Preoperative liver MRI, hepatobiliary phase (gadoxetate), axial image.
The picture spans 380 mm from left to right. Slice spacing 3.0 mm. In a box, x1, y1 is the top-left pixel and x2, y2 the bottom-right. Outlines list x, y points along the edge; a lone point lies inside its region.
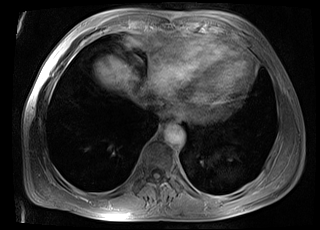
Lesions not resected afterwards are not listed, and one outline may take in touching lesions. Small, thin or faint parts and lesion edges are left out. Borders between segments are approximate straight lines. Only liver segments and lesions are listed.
{"S4": "outline 116,59 119,61 121,61 130,69 130,70 135,77 133,84 130,84 129,81 125,77 117,63", "S8": "outline 108,58 115,59 122,74 130,85 128,91 108,88 100,80 96,70 97,64"}
No lesion that was later resected is cut by this slice.